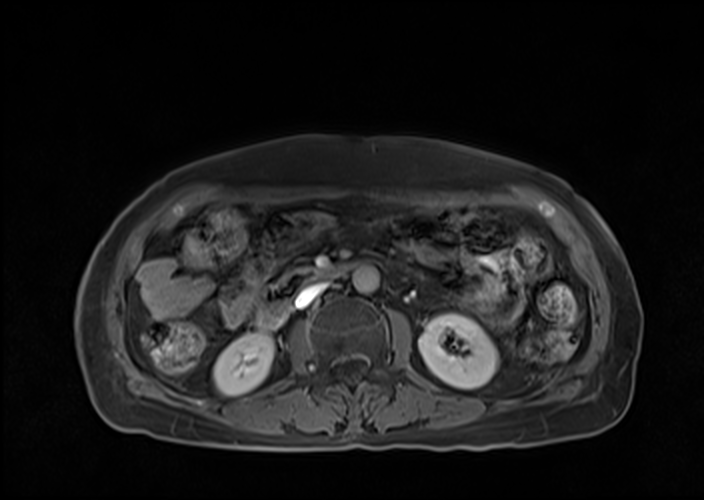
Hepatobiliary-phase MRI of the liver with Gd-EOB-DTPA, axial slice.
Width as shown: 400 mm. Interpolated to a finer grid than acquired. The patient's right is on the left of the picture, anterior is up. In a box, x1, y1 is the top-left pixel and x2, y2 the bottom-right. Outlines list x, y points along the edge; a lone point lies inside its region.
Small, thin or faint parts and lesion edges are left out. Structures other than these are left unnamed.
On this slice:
- Right back muscle group (paraspinal): x1=224 y1=392 x2=345 y2=431
- Left back muscle group (paraspinal): x1=364 y1=386 x2=481 y2=429